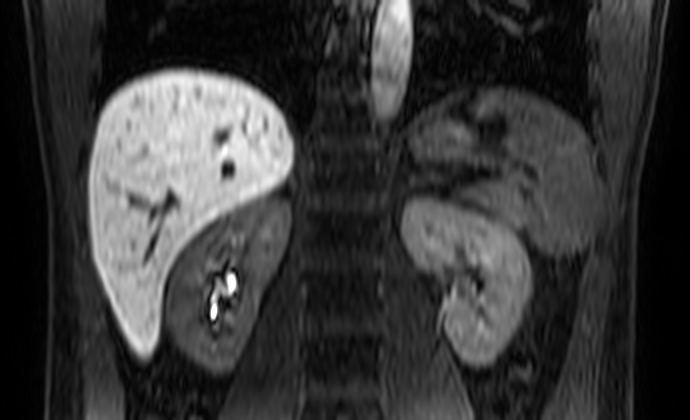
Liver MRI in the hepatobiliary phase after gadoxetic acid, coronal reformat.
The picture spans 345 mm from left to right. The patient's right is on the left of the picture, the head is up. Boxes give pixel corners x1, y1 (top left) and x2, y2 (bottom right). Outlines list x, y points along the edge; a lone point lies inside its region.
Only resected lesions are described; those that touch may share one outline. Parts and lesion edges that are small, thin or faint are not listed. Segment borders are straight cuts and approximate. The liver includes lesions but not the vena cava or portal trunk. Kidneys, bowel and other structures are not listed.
The liver occupies outline 165,68 216,72 260,92 277,109 293,145 293,158 289,170 274,187 219,211 179,249 163,281 157,338 149,354 141,355 132,346 96,266 88,185 94,141 106,105 127,84. The spleen lies at outline 485,92 524,92 575,121 585,137 593,185 586,247 547,251 528,230 538,173 526,159 514,158 522,154 514,146 520,141 510,138 516,129 502,111 478,114 476,97.